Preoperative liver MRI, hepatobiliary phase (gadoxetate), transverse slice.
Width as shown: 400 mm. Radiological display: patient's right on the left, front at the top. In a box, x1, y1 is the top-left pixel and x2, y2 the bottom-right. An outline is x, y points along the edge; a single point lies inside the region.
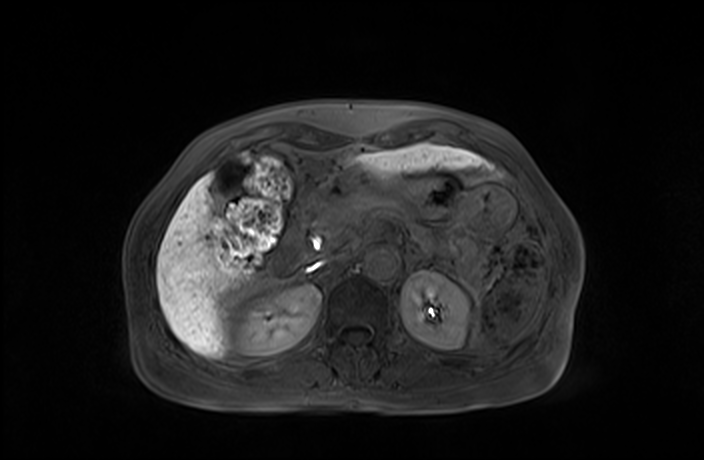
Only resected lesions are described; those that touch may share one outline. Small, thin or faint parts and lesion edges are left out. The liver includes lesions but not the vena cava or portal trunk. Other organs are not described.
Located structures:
- Liver: x1=158 y1=172 x2=223 y2=355 and x1=356 y1=144 x2=487 y2=177
- Spleen: x1=480 y1=244 x2=545 y2=341
- Right paraspinal muscle group (erector spinae): (290, 376)
- Left paraspinal muscle group (erector spinae): (412, 369)